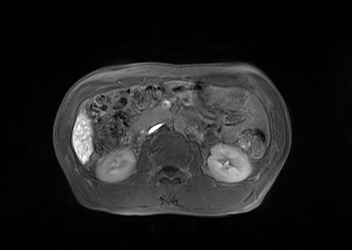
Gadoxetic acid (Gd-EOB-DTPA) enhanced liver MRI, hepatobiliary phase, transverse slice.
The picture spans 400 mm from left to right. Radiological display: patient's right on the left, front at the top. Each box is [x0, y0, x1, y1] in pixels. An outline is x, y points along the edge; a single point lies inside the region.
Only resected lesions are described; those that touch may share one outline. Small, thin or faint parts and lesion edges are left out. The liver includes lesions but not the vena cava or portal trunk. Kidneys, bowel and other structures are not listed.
The liver lies at [72, 112, 93, 163]. The right paraspinal muscle group lies at (142, 194). The left paraspinal muscle group lies at (198, 193).
No lesion that was later resected is cut by this slice.